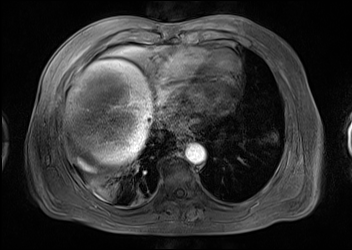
Gadoxetic acid (Gd-EOB-DTPA) enhanced liver MRI, hepatobiliary phase, transverse slice.
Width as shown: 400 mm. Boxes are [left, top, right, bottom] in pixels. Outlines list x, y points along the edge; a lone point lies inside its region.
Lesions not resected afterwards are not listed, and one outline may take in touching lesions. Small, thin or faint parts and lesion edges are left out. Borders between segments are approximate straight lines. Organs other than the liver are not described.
S4 lies at (141, 75). S7: outline 142,145 140,148 133,156 129,157 117,163 110,164 113,162 118,160 120,158 123,157 125,155 130,153 132,151 135,150 137,148 140,147. S8 lies at [64, 59, 152, 164]. The focal liver lesion is seen at [70, 73, 137, 147], lying in S8, measuring 89 mm on this slice, hypointense to the surrounding liver.